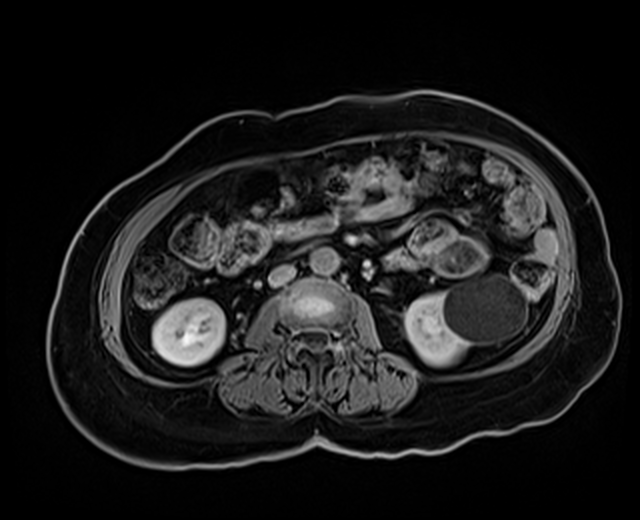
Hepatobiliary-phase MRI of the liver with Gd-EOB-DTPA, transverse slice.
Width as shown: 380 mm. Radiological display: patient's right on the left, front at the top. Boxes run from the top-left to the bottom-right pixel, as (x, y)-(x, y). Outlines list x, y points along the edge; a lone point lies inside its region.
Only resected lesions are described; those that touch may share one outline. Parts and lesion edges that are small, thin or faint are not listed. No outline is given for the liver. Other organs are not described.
The right paraspinal muscle group (erector spinae) is seen at outline (272, 370) (280, 380) (292, 370) (305, 376) (303, 399) (288, 399) (291, 404) (289, 413) (270, 413) (255, 403) (249, 407) (236, 407) (222, 401) (220, 382) (224, 378) (232, 374). The left paraspinal muscle group (erector spinae) is seen at outline (346, 366) (350, 378) (354, 368) (368, 378) (375, 378) (378, 368) (385, 368) (388, 374) (396, 376) (413, 376) (413, 399) (393, 409) (372, 405) (357, 413) (340, 413) (338, 402) (328, 399) (324, 382) (330, 368).